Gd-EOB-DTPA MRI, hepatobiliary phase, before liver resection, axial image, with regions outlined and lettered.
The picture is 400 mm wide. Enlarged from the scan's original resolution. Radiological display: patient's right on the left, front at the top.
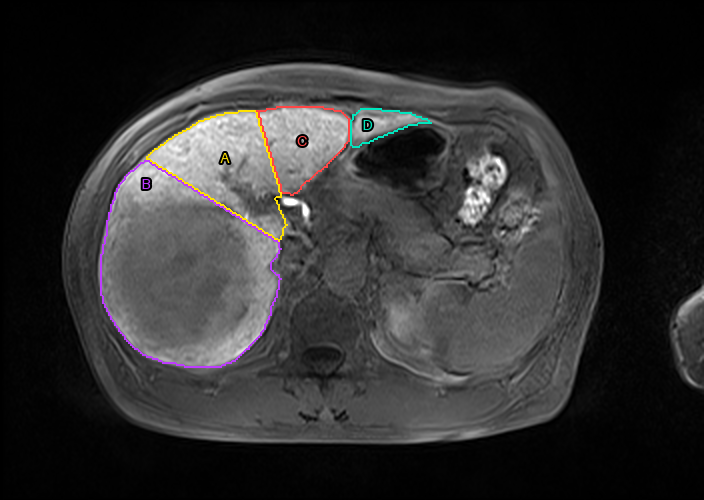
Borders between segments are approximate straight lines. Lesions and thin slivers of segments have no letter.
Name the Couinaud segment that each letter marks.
A: segment V
B: segment VI
C: segment IV
D: segment III